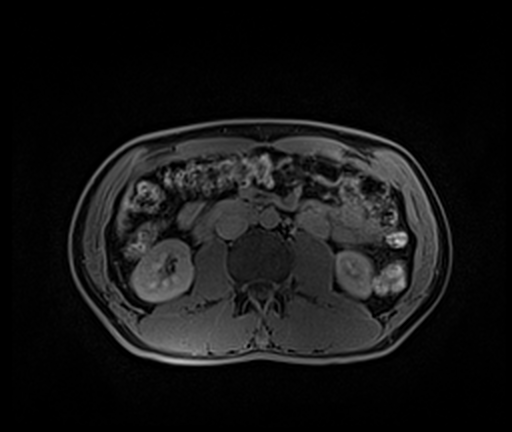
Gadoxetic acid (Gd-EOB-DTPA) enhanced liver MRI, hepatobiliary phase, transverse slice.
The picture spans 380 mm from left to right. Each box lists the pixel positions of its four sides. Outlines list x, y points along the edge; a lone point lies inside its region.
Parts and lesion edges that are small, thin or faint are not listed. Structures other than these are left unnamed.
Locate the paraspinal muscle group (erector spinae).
The right paraspinal muscle group (erector spinae) lies at left=140, top=302, right=259, bottom=353. The left paraspinal muscle group (erector spinae) occupies left=268, top=302, right=381, bottom=353.